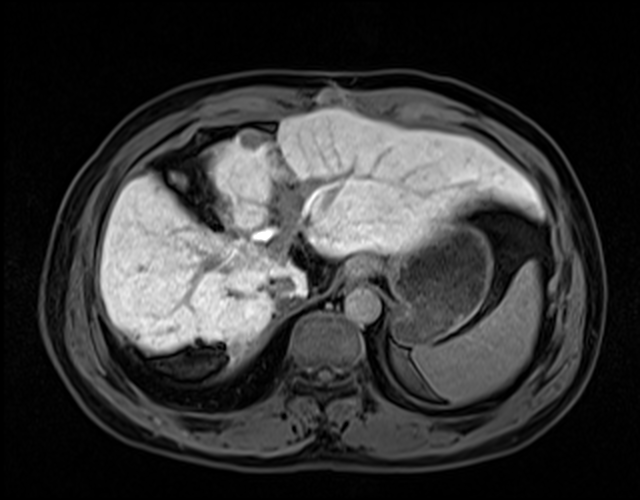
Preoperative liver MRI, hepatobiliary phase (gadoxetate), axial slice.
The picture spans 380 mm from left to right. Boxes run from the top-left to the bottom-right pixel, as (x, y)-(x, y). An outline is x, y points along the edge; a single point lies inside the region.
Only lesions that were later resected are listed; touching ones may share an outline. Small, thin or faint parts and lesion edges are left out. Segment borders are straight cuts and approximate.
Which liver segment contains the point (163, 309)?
Segment VII.
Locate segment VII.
Outline (104, 264) (269, 278) (271, 315) (249, 339) (228, 341) (194, 337) (171, 349) (150, 349) (138, 343) (112, 319) (102, 289).
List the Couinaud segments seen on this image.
Segments I, III, IV, VII and VIII.
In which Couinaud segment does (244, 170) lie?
Segment IV.
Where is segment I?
Outline (284, 262) (291, 262) (305, 272) (307, 276) (307, 293) (305, 295) (294, 293) (294, 284) (287, 277) (274, 275) (274, 264) (283, 264).